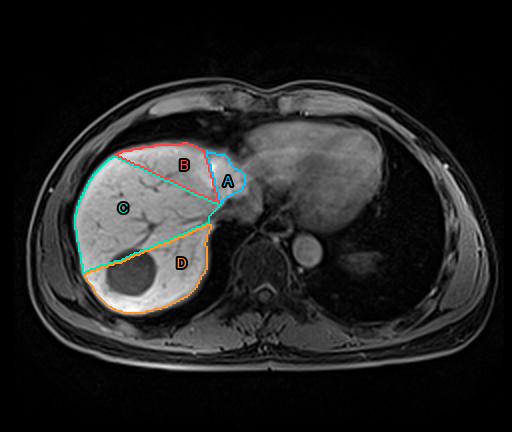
Gd-EOB-DTPA MRI, hepatobiliary phase, before liver resection, axial image, with regions outlined and lettered.
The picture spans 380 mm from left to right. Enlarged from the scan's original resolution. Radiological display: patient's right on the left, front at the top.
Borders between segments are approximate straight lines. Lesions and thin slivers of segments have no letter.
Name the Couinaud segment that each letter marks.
A: segment II (left lateral section, superior)
B: segment IV (left medial section)
C: segment VIII (right anterior section, superior)
D: segment VII (right posterior section, superior)